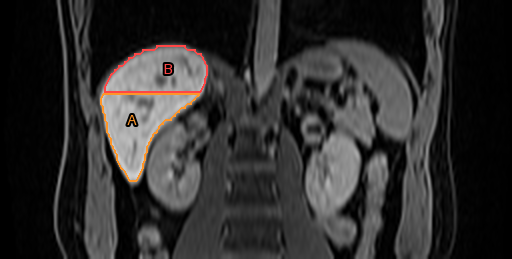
Hepatobiliary-phase MRI of the liver with Gd-EOB-DTPA, coronal reformat, with regions outlined and lettered.
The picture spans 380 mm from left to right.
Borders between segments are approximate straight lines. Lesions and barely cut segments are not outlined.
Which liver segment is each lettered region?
A: segment 6
B: segment 7